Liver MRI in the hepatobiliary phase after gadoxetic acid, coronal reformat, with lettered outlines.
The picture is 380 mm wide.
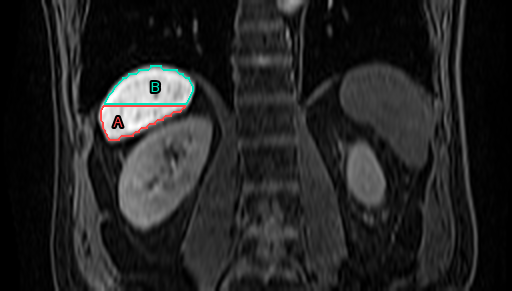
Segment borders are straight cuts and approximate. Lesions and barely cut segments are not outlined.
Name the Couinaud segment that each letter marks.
A: segment VI (right posterior section, inferior)
B: segment VII (right posterior section, superior)